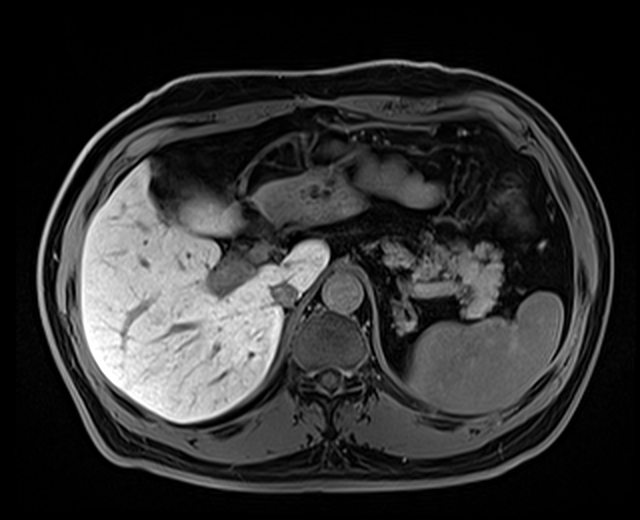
Gadoxetic acid (Gd-EOB-DTPA) enhanced liver MRI, hepatobiliary phase, axial slice.
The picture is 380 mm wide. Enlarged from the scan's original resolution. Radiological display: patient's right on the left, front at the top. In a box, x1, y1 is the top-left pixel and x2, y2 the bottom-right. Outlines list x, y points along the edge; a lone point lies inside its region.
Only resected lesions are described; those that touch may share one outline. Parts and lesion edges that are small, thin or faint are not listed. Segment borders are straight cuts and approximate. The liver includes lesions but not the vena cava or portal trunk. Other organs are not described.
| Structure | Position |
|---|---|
| liver | outline 140,164 149,168 147,197 166,222 179,222 180,208 194,196 235,210 237,225 229,233 205,236 219,248 205,276 218,298 306,240 323,242 329,252 301,297 289,283 269,288 281,327 267,371 243,399 213,417 182,423 148,409 102,371 88,343 82,319 86,234 |
| spleen | outline 540,294 557,298 563,312 563,323 547,363 517,393 497,407 450,409 430,403 414,389 418,346 430,328 438,324 455,324 463,328 492,318 515,324 520,306 |
| lesion | outline 154,308 161,308 165,312 165,319 163,321 160,321 159,323 152,323 150,321 148,314; located in segment 5; longest diameter 11 mm here |